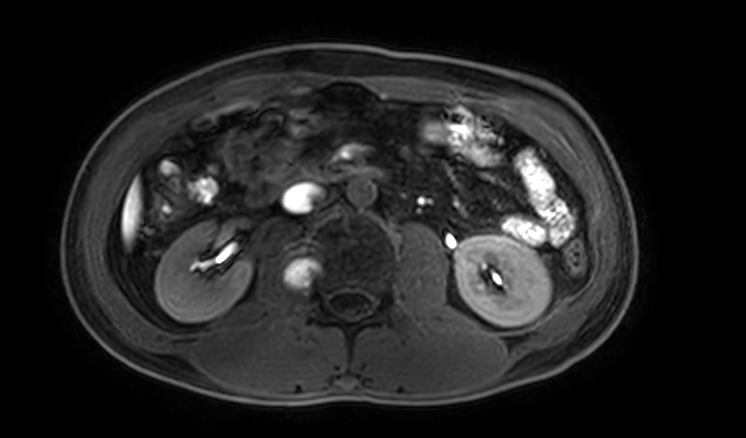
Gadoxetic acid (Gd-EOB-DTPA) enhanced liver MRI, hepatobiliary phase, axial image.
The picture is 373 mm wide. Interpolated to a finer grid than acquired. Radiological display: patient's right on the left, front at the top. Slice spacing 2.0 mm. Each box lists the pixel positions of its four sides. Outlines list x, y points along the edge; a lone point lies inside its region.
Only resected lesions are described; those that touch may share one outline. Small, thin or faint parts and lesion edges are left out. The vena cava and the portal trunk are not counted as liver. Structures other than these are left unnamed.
Liver: left=122, top=170, right=141, bottom=245. The right paraspinal muscle group (erector spinae) is seen at left=192, top=296, right=347, bottom=393. Left paraspinal muscle group (erector spinae): left=352, top=306, right=507, bottom=393.